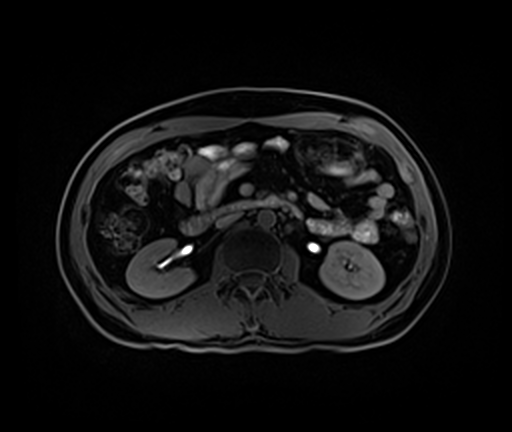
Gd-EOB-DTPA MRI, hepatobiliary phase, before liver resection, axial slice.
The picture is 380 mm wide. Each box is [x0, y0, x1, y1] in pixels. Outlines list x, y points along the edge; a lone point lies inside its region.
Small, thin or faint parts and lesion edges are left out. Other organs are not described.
Right paraspinal muscle group: outline 202,294 217,294 224,304 229,304 234,298 241,298 245,302 247,317 243,320 243,331 239,337 220,337 219,333 150,331 136,317 136,312 173,312 178,306 183,306 188,300. The left paraspinal muscle group is seen at outline 290,296 315,298 332,312 371,312 371,319 351,335 270,335 266,324 262,323 258,315 258,302 277,302 287,300.